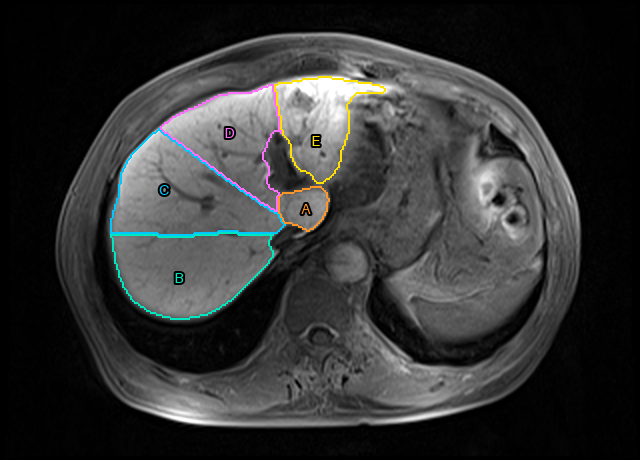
Gd-EOB-DTPA MRI, hepatobiliary phase, before liver resection, transverse slice, with regions outlined and lettered.
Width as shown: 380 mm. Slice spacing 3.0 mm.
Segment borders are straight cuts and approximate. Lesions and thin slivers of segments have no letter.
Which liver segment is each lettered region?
A: segment I (caudate lobe)
B: segment VII (right posterior section, superior)
C: segment VIII (right anterior section, superior)
D: segment IV (left medial section)
E: segment III (left lateral section, inferior)